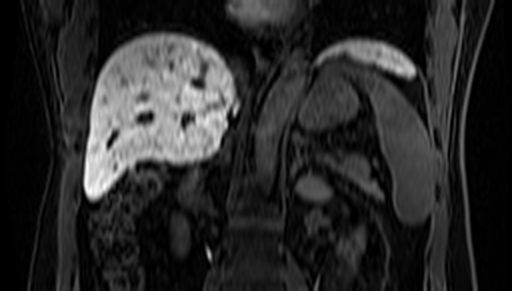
Gd-EOB-DTPA MRI, hepatobiliary phase, before liver resection, coronal reformat.
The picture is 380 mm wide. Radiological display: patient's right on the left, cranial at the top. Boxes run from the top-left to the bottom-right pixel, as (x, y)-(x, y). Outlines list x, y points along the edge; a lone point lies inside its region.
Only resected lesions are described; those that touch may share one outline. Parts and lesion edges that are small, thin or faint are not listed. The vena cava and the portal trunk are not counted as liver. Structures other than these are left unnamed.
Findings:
- Liver: box (84, 32)-(233, 197) and outline (341, 40) (380, 40) (382, 44) (390, 44) (393, 49) (407, 57) (413, 65) (413, 71) (410, 76) (401, 76) (391, 68) (379, 68) (371, 60) (357, 60) (349, 52) (336, 52) (334, 56) (322, 55) (326, 49) (330, 49) (333, 44) (339, 44)
- Spleen: outline (334, 65) (357, 65) (385, 77) (405, 98) (427, 134) (431, 196) (421, 225) (402, 225) (400, 221) (394, 166) (380, 144) (386, 140) (380, 132) (382, 126) (374, 120) (380, 116) (378, 106) (351, 76) (335, 72)
No lesion that was later resected is cut by this slice.